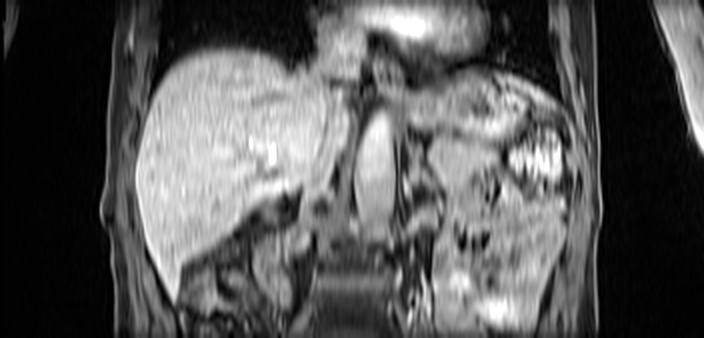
Gd-EOB-DTPA MRI, hepatobiliary phase, before liver resection, coronal reformatted image.
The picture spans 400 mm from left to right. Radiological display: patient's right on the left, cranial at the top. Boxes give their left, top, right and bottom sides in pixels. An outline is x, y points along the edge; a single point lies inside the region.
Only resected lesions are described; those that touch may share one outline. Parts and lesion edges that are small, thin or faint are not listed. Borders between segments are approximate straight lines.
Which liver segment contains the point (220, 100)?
Segment 8.
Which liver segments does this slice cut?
Segments 1, 5 and 8.
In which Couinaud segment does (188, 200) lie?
Segment 5.